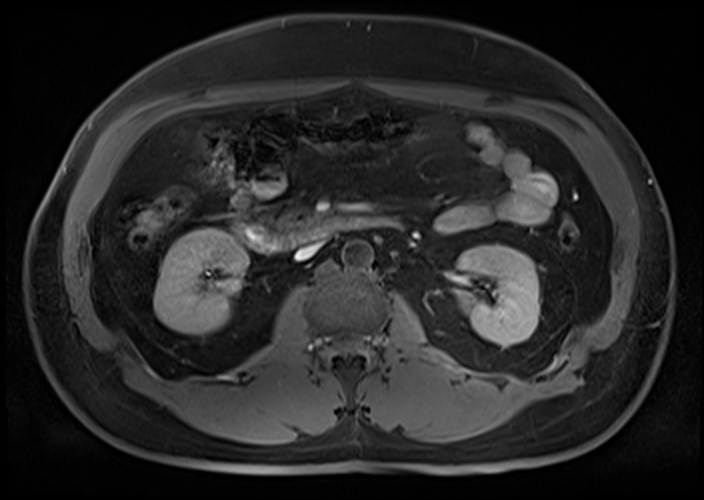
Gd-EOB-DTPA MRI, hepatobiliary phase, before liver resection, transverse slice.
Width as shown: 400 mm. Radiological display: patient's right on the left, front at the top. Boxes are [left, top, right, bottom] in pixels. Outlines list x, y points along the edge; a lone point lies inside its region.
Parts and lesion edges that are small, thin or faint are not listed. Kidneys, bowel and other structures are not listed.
{"right paraspinal muscle group (erector spinae)": "[186, 368, 345, 443]", "left paraspinal muscle group (erector spinae)": "[360, 360, 503, 439]"}